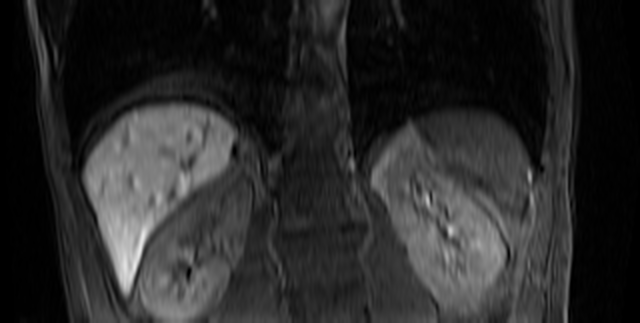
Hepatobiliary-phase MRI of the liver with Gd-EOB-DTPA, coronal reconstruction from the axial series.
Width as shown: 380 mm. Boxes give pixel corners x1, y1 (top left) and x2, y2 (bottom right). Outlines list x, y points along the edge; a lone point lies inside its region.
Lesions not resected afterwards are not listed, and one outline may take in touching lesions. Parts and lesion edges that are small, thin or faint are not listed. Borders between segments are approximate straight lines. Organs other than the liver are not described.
Segment 6: outline 87,166 221,167 221,170 208,181 189,186 147,233 131,286 125,292 118,281 114,258 98,213 90,200 86,185. Segment 7 occupies x1=88 y1=106 x2=233 y2=166.
No lesion that was later resected is cut by this slice.